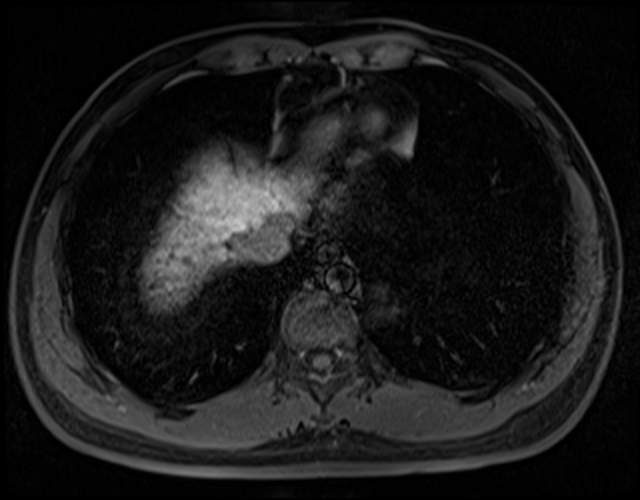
Preoperative liver MRI, hepatobiliary phase (gadoxetate), transverse slice.
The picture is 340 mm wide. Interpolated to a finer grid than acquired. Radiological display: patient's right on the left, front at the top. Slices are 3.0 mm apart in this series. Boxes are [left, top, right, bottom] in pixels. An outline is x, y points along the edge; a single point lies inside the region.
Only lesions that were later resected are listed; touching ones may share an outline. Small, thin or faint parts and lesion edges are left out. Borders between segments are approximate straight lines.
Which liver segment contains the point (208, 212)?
Segment VIII.
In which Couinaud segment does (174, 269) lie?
Segment VII.
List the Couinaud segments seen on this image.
Segments IV, VII and VIII.
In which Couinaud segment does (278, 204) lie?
Segment IV.